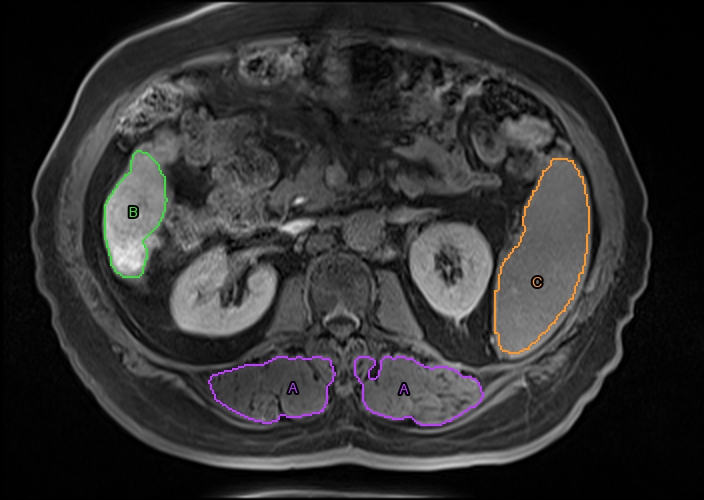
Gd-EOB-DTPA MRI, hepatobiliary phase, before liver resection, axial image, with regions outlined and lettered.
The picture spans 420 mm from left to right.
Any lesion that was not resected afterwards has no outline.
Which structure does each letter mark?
A: back muscle group (paraspinal)
B: liver
C: spleen